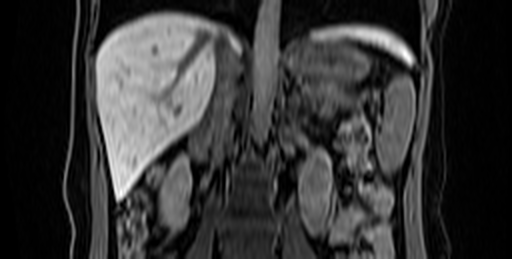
Hepatobiliary-phase MRI of the liver with Gd-EOB-DTPA, coronal reconstruction from the axial series.
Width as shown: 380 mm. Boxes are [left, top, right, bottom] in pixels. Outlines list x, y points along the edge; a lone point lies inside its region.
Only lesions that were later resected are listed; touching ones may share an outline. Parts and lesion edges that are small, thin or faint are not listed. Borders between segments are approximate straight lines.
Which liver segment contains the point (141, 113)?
Segment 6.
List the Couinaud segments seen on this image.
Segments 2, 6 and 7.
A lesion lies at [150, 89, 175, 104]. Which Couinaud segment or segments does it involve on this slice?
Segment 6.
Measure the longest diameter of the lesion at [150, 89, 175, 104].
About 21 mm.
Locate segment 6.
Outline 98,73 213,73 211,91 199,120 191,124 184,133 180,133 174,141 170,141 143,167 123,197 116,197 114,193 106,138 98,108.
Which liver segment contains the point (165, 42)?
Segment 7.